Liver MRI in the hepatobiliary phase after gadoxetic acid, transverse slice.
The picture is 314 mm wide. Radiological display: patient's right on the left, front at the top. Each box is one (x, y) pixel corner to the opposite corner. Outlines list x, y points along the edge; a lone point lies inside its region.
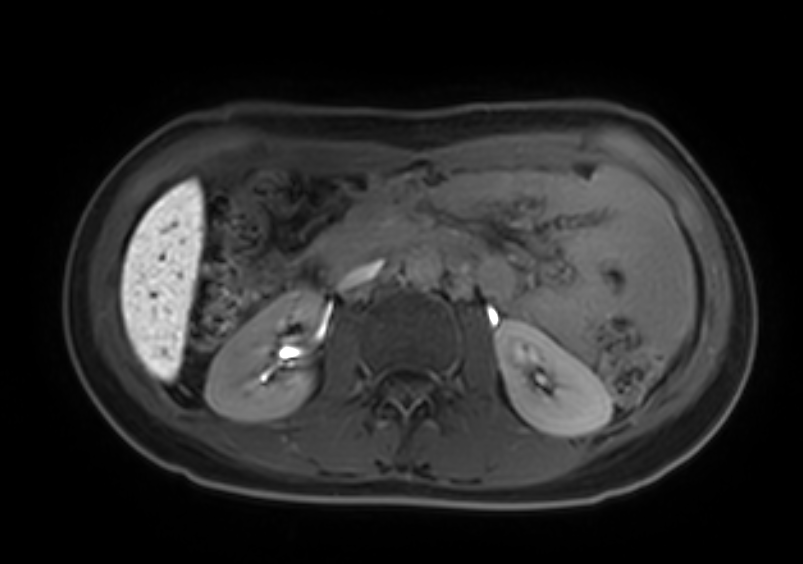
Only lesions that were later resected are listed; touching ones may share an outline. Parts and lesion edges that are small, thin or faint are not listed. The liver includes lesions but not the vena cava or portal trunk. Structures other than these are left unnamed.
The liver lies at (122, 183) to (201, 377). The spleen lies at (595, 167) to (693, 342). The right paraspinal muscle group (erector spinae) occupies (219, 403) to (398, 472). Left paraspinal muscle group (erector spinae): (410, 414) to (573, 485).